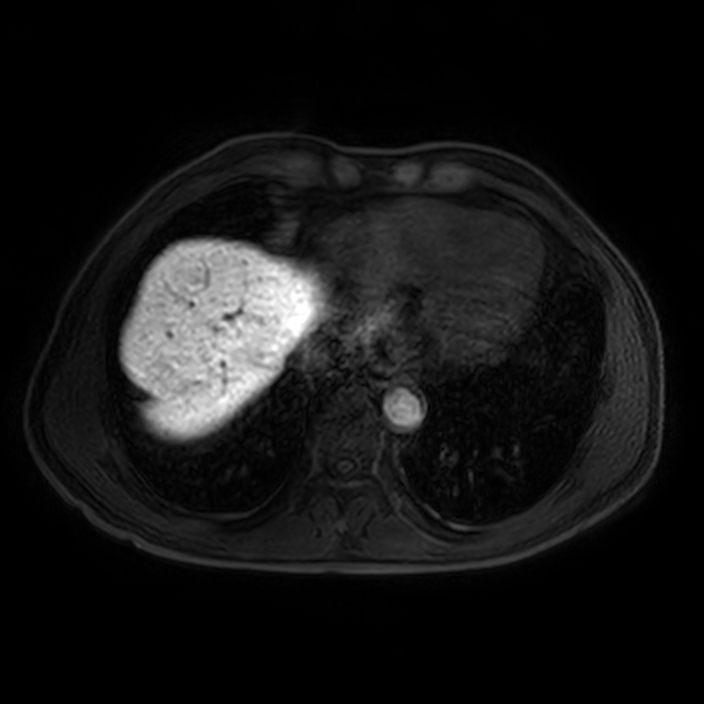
Liver MRI in the hepatobiliary phase after gadoxetic acid, transverse slice.
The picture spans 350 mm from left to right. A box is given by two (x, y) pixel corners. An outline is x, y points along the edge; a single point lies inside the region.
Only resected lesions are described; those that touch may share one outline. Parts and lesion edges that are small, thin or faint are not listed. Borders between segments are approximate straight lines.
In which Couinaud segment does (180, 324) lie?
S8.
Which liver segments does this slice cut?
S4, S7 and S8.
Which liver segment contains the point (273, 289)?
S4.
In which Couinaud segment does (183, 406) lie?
S7.